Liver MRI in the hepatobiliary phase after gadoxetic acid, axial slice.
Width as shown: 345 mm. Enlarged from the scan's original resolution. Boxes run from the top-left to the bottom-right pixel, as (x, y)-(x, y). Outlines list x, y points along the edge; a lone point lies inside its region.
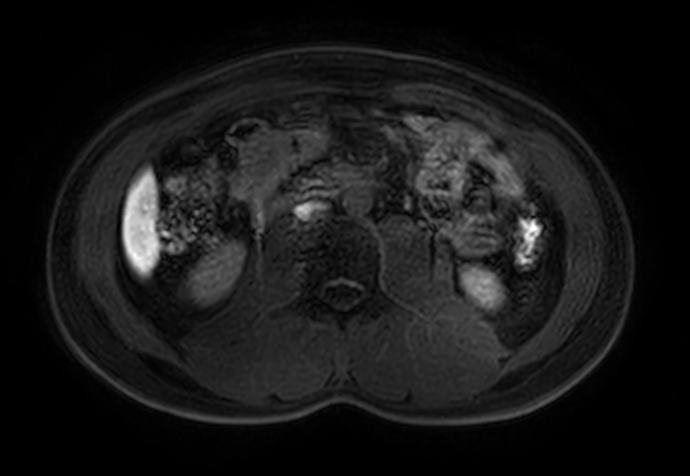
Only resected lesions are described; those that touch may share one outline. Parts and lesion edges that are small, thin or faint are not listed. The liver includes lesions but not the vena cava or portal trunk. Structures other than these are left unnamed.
The liver lies at (124, 174)-(157, 271). The right paraspinal musculature is seen at (188, 318)-(331, 399). Left paraspinal musculature: (352, 318)-(499, 399).
This slice passes through no resected lesion.